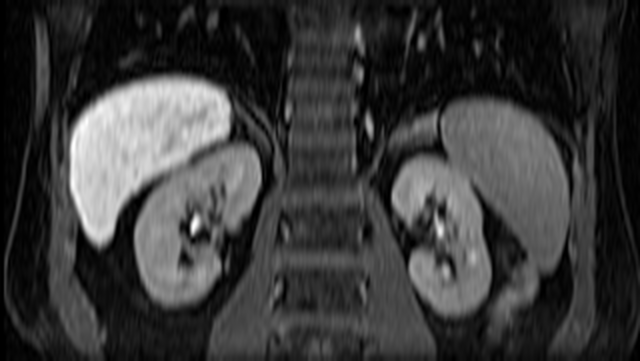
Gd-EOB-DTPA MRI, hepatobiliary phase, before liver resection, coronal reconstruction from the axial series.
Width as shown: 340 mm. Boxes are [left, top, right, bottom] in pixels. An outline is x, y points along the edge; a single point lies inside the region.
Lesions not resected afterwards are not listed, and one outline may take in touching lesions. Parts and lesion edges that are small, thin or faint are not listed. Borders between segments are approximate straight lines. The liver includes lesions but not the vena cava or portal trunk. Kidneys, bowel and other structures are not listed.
The liver is seen at outline 135,79 204,79 207,85 214,85 227,97 229,128 222,140 215,140 212,146 201,146 184,163 163,168 151,179 143,179 121,204 107,241 93,242 82,224 70,184 72,136 87,107 92,107 109,90 132,85. The spleen is seen at outline 456,102 516,107 547,136 563,176 561,184 567,187 563,195 569,221 561,232 554,264 533,264 518,232 480,190 478,181 452,162 440,133 440,119.